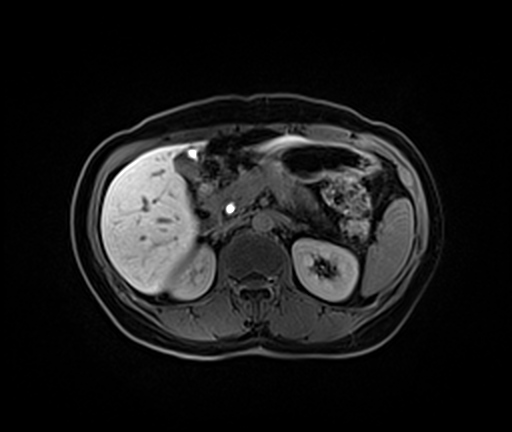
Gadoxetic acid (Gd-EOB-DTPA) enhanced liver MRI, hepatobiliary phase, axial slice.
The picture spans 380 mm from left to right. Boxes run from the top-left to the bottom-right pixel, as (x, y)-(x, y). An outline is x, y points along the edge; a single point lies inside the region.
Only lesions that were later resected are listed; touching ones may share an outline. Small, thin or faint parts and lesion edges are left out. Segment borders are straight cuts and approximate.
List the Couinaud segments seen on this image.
Segments III, V and VI.
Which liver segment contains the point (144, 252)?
Segment VI.
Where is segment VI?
(102, 218)-(195, 293).